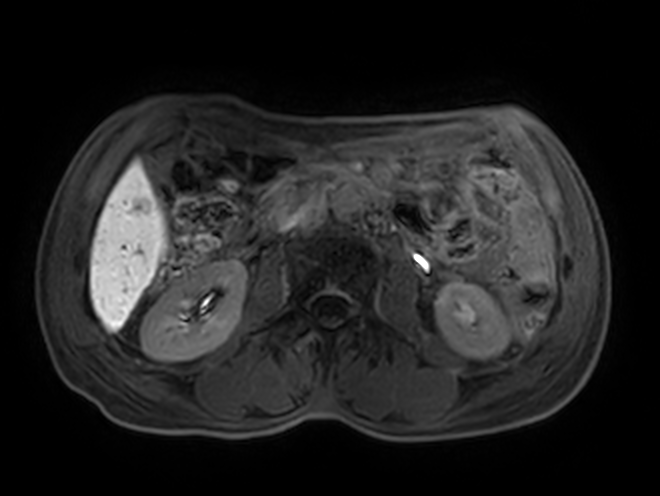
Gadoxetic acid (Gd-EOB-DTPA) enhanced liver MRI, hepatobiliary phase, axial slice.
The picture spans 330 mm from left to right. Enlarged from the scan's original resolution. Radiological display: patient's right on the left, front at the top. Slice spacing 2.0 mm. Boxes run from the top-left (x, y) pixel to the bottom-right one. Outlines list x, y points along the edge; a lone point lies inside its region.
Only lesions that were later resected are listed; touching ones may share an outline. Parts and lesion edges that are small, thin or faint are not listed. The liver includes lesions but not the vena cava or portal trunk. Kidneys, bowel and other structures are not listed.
The liver occupies outline 132,164 141,166 161,216 163,247 157,254 149,283 141,290 125,321 112,329 94,307 90,287 92,252 108,198. The right paraspinal muscle group is seen at outline 260,332 267,337 259,349 271,356 280,372 288,350 307,354 311,383 295,397 287,394 293,405 285,411 242,403 245,413 239,419 212,413 198,401 196,382 212,368 233,364. The left paraspinal muscle group occupies outline 360,358 367,358 368,376 380,358 390,366 396,358 407,358 420,370 451,376 457,382 457,395 445,411 429,419 410,419 395,409 379,419 362,415 340,379 340,366. Liver lesion: outline 134,198 145,198 151,204 151,211 149,213 138,213 132,205 132,200, 11 mm across on this slice, hypointense relative to the liver.